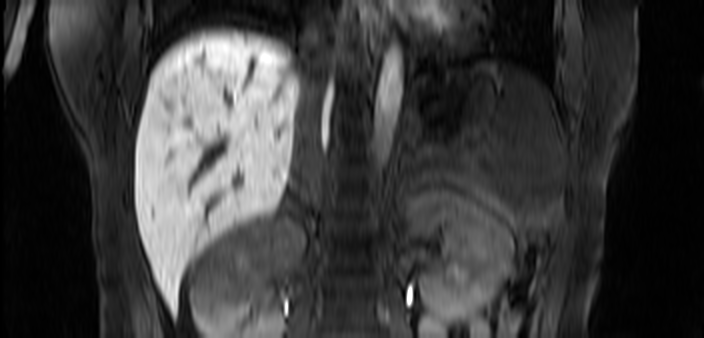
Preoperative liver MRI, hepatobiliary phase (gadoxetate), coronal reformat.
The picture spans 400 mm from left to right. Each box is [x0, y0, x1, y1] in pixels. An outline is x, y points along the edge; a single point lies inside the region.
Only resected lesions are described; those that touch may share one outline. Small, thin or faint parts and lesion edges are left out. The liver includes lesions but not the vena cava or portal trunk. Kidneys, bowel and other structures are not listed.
The liver lies at outline 219,21 252,26 255,32 266,32 287,43 299,85 289,178 270,216 250,216 244,226 231,226 218,242 199,252 194,263 185,265 174,320 152,278 154,270 138,230 134,204 136,138 154,64 179,37 186,37 197,26 217,26 and outline 328,85 333,85 333,98 331,101 331,114 329,117 329,141 327,143 327,146 323,147 322,146 322,107 324,104 324,96 328,88. Spleen: outline 513,79 528,79 531,85 537,85 551,112 555,141 559,143 557,178 539,194 516,194 514,189 508,188 506,180 500,178 502,170 494,167 506,162 504,101 506,85.
This slice passes through no resected lesion.